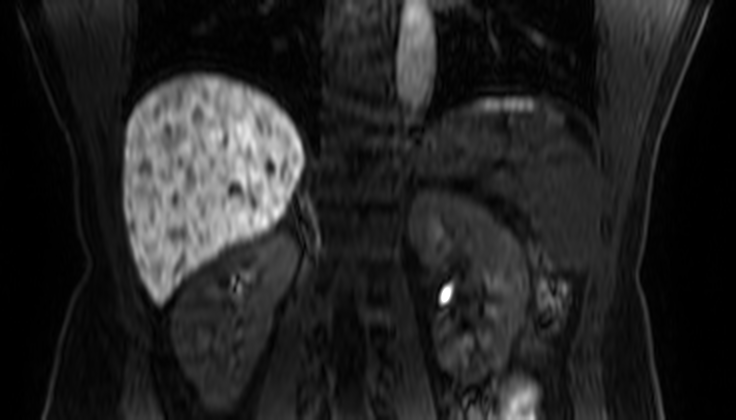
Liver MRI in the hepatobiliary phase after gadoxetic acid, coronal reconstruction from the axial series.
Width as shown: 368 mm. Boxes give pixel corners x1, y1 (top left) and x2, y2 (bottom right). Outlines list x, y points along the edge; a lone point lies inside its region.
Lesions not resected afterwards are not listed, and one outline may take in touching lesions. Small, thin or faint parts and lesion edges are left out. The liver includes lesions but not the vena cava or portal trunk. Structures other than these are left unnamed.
{"liver": "x1=122 y1=72 x2=303 y2=306 and x1=480 y1=96 x2=565 y2=111", "spleen": "x1=512 y1=128 x2=601 y2=271"}